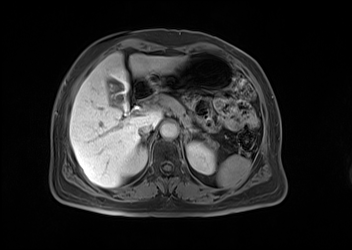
Hepatobiliary-phase MRI of the liver with Gd-EOB-DTPA, transverse slice.
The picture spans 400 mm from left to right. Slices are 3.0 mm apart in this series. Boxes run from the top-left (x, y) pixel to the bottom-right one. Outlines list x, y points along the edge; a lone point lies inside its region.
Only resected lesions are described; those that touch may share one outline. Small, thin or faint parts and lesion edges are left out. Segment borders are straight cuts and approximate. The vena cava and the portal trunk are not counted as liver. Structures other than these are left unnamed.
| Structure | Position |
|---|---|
| liver | outline 117,51 122,55 122,68 110,71 106,77 109,103 121,111 123,118 144,116 147,112 157,109 161,111 162,118 155,126 140,125 137,129 140,141 127,175 121,177 122,184 107,188 93,184 80,167 71,146 69,120 76,94 83,82 100,62 and box (129, 53) to (187, 76) |
| spleen | (217, 156) to (248, 185) |